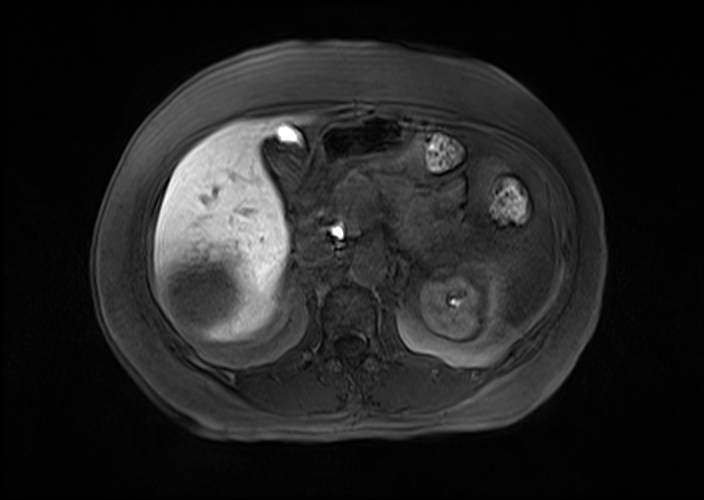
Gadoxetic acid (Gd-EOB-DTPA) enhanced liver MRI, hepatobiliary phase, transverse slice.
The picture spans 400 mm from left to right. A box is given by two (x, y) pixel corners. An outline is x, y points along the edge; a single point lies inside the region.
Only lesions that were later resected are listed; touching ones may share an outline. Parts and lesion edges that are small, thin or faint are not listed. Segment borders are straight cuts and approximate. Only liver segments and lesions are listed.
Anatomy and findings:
- Segment 5: outline (236, 122) (255, 122) (263, 134) (257, 144) (257, 161) (281, 206) (285, 234) (283, 251) (160, 211) (178, 162) (212, 132)
- Segment 6: outline (158, 212) (283, 252) (263, 319) (253, 331) (239, 337) (208, 337) (184, 327) (166, 309) (154, 275) (154, 226)
- Hepatic lesion: outline (200, 260) (221, 262) (235, 276) (237, 284) (235, 309) (231, 315) (205, 327) (186, 323) (168, 303) (164, 293) (170, 272) (182, 264); located in segment 6; measuring 43 mm on this slice; hypointense to the surrounding liver